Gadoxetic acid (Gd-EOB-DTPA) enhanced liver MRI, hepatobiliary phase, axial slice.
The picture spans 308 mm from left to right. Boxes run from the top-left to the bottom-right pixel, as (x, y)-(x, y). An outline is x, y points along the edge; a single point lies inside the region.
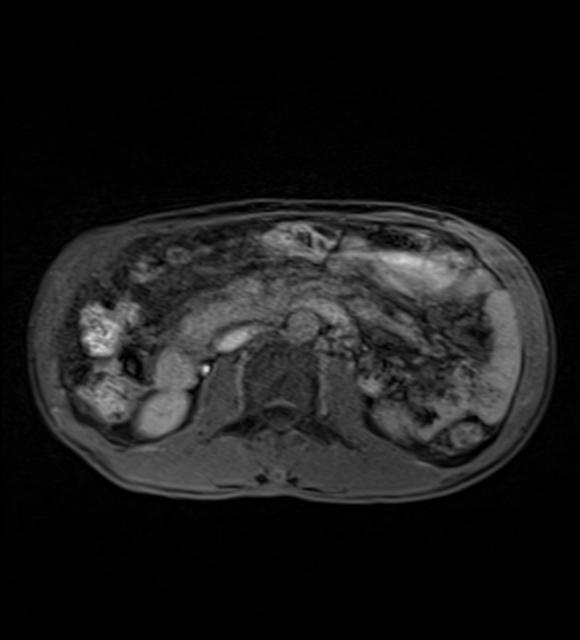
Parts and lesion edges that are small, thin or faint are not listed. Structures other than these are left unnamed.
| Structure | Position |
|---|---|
| right paraspinal muscle group | (226, 462) |
| left paraspinal muscle group | (334, 468) |